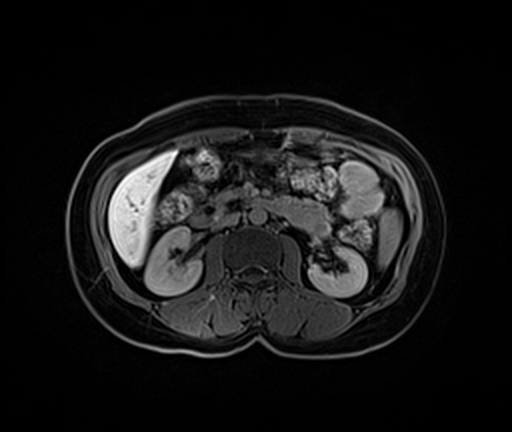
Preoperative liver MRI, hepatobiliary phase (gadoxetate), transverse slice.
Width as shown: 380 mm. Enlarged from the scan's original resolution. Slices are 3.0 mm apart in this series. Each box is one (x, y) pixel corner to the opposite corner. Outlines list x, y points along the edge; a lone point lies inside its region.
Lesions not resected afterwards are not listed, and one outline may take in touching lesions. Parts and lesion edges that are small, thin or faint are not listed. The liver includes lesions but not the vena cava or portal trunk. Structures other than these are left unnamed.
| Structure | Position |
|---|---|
| liver | outline 168,152 173,154 173,161 151,200 147,214 147,239 141,263 128,265 118,253 110,235 108,212 112,196 130,172 |
| spleen | outline 392,210 395,210 397,212 397,221 399,222 399,237 397,238 397,243 395,244 395,251 393,252 393,255 385,263 382,263 380,261 380,236 382,235 382,214 384,212 391,212 |
| right back muscle group (paraspinal) | outline 218,292 249,296 251,313 241,322 241,331 229,335 219,331 213,335 192,333 174,325 162,315 162,308 166,304 197,304 213,298 |
| left back muscle group (paraspinal) | outline 284,292 320,306 349,308 349,321 329,335 308,337 304,333 304,328 310,322 304,319 293,335 280,335 272,331 264,319 262,298 266,294 279,296 |